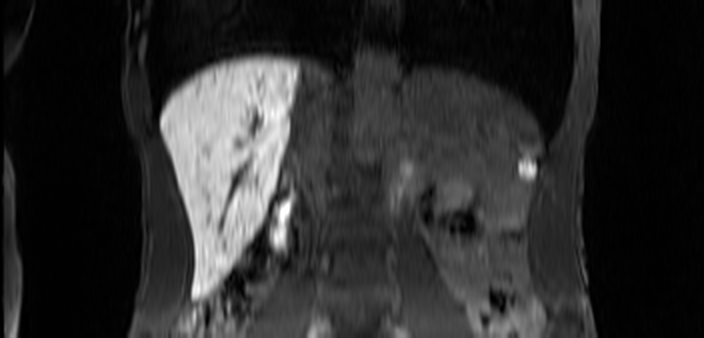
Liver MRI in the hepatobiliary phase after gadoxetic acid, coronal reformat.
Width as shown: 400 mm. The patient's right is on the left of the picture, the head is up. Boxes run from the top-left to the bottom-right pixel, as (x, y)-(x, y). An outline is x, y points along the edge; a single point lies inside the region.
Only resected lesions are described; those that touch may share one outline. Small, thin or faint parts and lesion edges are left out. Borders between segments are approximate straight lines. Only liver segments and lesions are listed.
Anatomy and findings:
- Segment VI: outline (160, 127) (289, 127) (285, 151) (279, 159) (277, 188) (269, 196) (261, 225) (251, 241) (245, 244) (243, 252) (237, 254) (227, 273) (206, 295) (192, 294) (196, 278) (192, 228) (178, 188) (174, 159) (170, 157)
- Segment VII: outline (245, 53) (272, 53) (275, 58) (295, 59) (299, 83) (287, 112) (289, 126) (160, 126) (166, 101) (191, 74) (206, 69) (209, 63) (220, 63) (223, 58) (242, 58)
No lesion that was later resected is cut by this slice.